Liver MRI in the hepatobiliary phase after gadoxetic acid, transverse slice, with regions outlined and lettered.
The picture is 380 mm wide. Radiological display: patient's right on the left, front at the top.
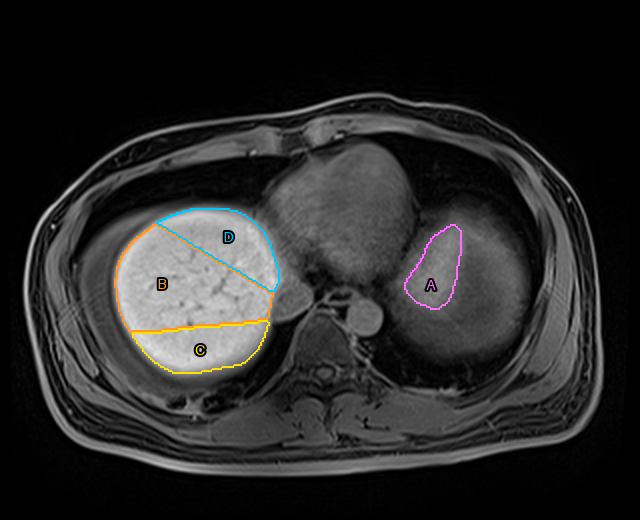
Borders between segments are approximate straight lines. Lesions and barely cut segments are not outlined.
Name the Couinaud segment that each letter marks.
A: segment II
B: segment VIII
C: segment VII
D: segment IV